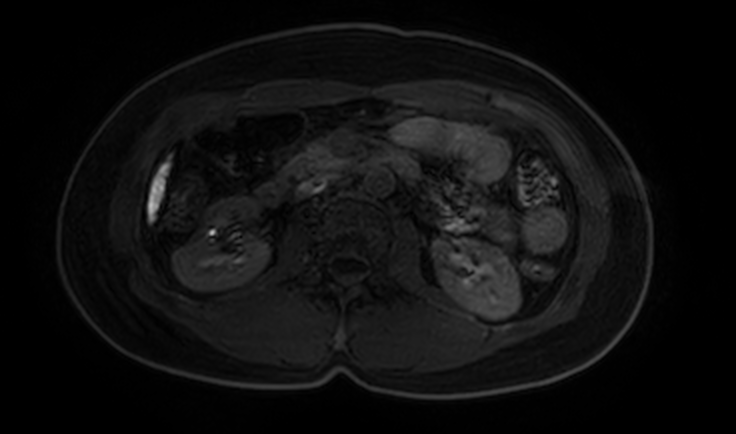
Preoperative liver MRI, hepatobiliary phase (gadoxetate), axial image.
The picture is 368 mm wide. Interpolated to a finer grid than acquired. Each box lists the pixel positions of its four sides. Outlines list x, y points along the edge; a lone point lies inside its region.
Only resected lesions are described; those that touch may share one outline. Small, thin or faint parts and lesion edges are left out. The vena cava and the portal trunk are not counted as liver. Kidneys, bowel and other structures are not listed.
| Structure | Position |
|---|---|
| liver | outline (172, 156) (175, 157) (171, 162) (169, 181) (167, 182) (167, 189) (165, 190) (163, 205) (150, 221) (148, 210) (146, 209) (148, 190) (152, 182) (158, 177) (162, 166) |
| right back muscle group (paraspinal) | outline (278, 286) (299, 286) (318, 304) (329, 306) (339, 318) (333, 343) (323, 359) (254, 359) (214, 337) (208, 321) (210, 310) (271, 294) |
| left back muscle group (paraspinal) | outline (398, 300) (433, 304) (456, 318) (473, 322) (489, 335) (471, 355) (455, 363) (388, 367) (364, 361) (350, 339) (354, 308) (366, 304) (389, 308) |
This slice passes through no resected lesion.